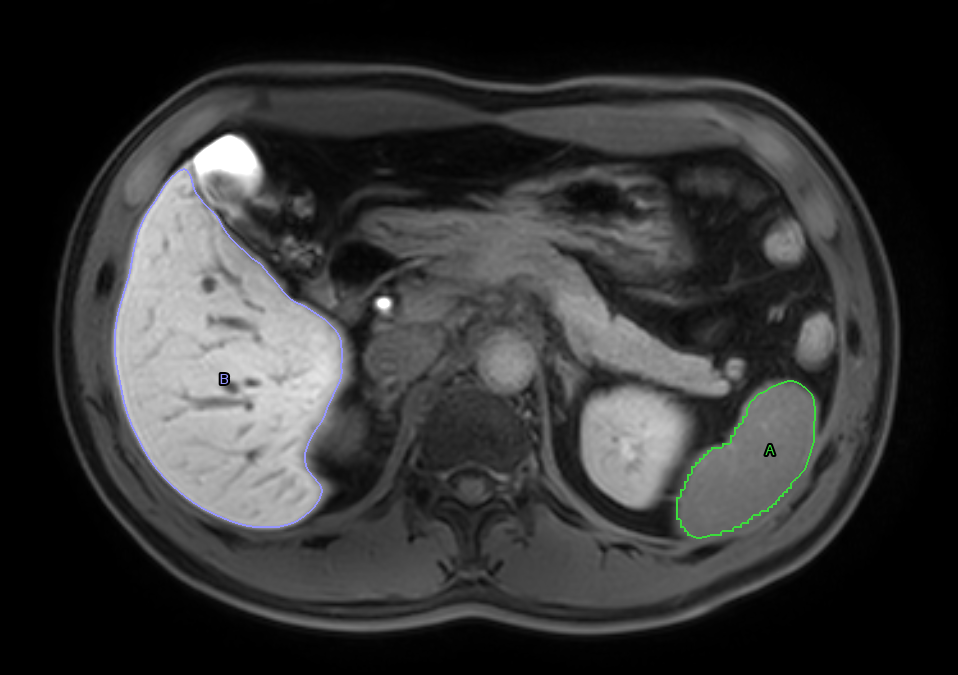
Preoperative liver MRI, hepatobiliary phase (gadoxetate), axial slice, with lettered outlines.
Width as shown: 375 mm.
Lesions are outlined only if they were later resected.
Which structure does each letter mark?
A: spleen
B: liver